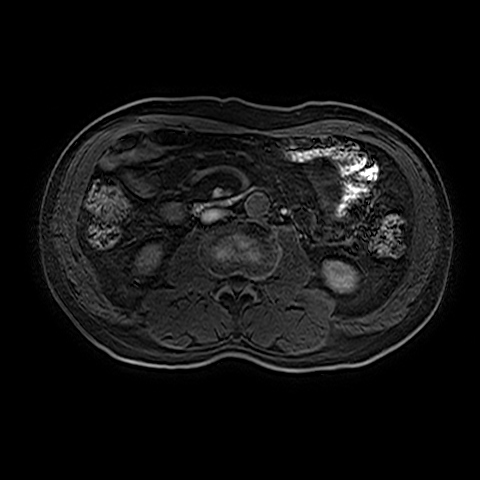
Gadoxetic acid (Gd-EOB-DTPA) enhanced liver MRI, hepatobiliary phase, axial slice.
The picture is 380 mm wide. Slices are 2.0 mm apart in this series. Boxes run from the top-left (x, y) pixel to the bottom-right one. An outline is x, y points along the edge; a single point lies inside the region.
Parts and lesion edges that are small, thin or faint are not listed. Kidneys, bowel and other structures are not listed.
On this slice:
- Right paraspinal muscle group: outline 213,300 231,309 232,314 232,327 216,341 200,342 192,339 184,347 174,347 160,342 147,327 148,313 168,309 179,301 189,303
- Left paraspinal muscle group: outline 266,300 270,300 276,306 300,310 306,315 325,322 327,333 317,348 301,353 287,353 278,352 274,346 262,347 256,344 243,327 242,319 245,309 261,305